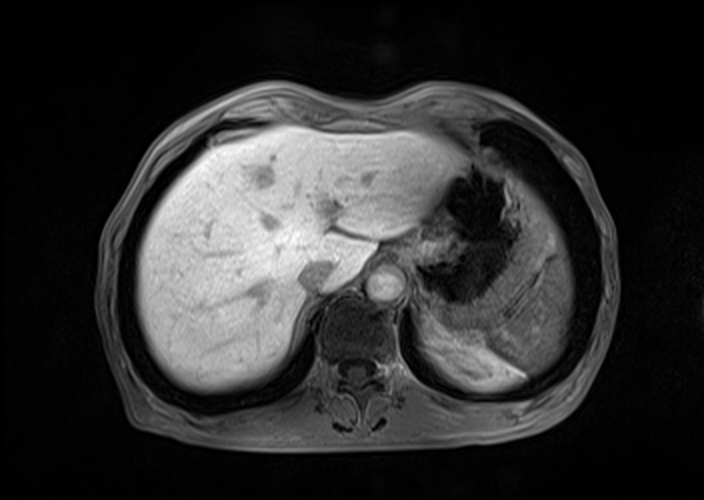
Gd-EOB-DTPA MRI, hepatobiliary phase, before liver resection, axial image.
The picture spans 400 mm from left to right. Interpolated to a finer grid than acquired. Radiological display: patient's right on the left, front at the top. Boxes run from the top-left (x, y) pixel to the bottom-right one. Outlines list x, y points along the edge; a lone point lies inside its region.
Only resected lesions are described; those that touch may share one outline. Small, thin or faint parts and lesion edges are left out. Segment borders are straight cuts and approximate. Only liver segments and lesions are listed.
S1 is seen at outline 330,234 343,234 350,240 377,240 377,251 365,260 365,265 351,281 335,289 324,289 332,266 312,261 312,256. S2 lies at outline 386,132 417,132 443,142 453,171 437,186 413,229 378,241 334,227 334,134. S4: outline 268,128 311,128 333,134 333,233 319,244 311,261 306,261 200,159 216,144 249,140. S7 is seen at outline 296,282 298,286 305,286 305,301 297,314 291,345 283,359 263,379 225,393 200,393 174,381 160,371 152,359 142,335 142,324. S8 occupies outline 196,156 309,263 301,268 295,283 140,323 136,315 136,278 144,228 162,192 192,165 190,162. The lesion is seen at outline 254,166 267,166 268,168 271,168 275,174 273,183 267,187 264,187 263,189 258,189 256,184 253,181 250,181 250,170, located in S4, longest diameter 15 mm here, hypointense relative to the liver.